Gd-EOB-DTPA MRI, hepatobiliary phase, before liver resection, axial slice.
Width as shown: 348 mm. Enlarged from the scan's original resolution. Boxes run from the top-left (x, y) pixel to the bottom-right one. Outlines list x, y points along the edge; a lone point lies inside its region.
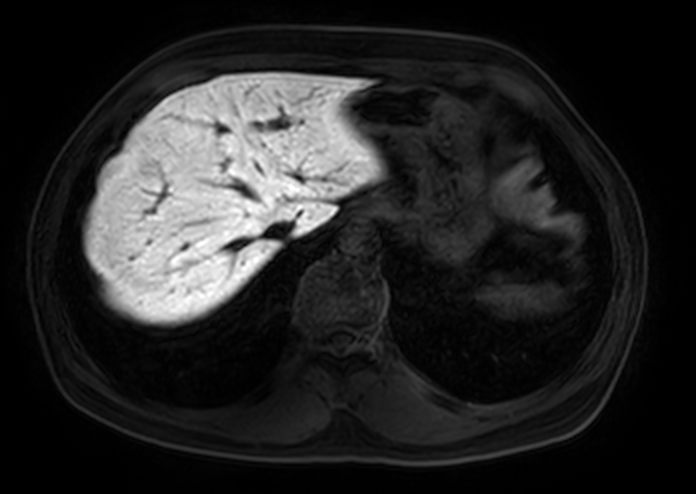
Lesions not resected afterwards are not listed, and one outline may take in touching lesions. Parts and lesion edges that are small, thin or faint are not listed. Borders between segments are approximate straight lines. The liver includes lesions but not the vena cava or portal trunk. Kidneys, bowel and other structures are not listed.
Located structures:
- Liver: outline 288,72 373,80 345,98 341,117 377,154 387,177 352,191 311,233 290,239 293,221 270,221 255,237 283,246 273,263 237,297 230,293 199,319 150,323 112,307 84,251 84,220 102,166 122,153 128,132 168,94 230,74
- Spleen: outline 534,282 557,284 561,290 561,309 551,315 526,321 496,317 484,303 482,284 519,286
This slice passes through no resected lesion.